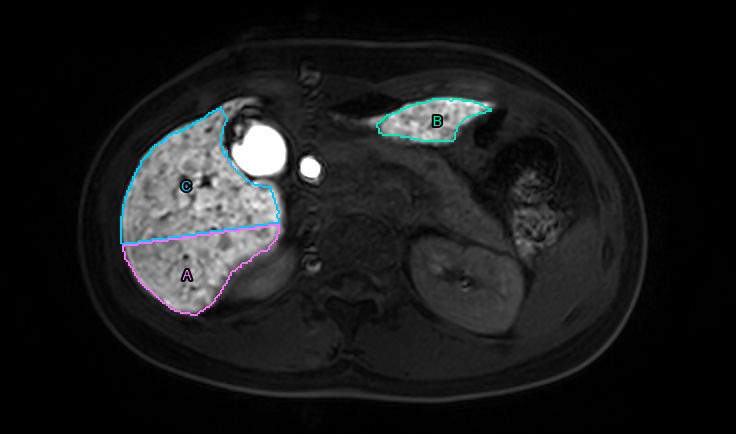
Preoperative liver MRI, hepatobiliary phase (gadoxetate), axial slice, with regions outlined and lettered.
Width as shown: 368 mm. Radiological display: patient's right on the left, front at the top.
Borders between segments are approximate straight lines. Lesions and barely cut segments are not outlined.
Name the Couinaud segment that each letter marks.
A: segment VI
B: segment III
C: segment V